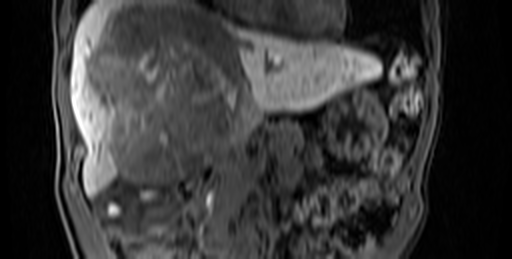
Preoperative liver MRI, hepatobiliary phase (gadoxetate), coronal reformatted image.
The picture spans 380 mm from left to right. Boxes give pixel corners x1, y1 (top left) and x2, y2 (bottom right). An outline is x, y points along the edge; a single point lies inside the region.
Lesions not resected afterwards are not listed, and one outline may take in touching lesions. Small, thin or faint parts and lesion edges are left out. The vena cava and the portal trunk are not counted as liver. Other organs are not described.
Liver: outline 92,0 189,0 202,16 216,16 232,28 373,49 371,55 385,71 373,72 372,80 361,80 313,108 265,112 250,141 216,153 207,172 191,173 190,181 133,185 117,177 88,197 82,176 88,146 78,132 70,90 76,25. The focal liver lesion is seen at outline 130,0 185,0 237,37 243,91 233,140 243,144 212,149 215,156 180,181 129,181 118,172 110,146 128,106 90,83 106,25, 141 mm across on this slice, darker than the surrounding parenchyma.